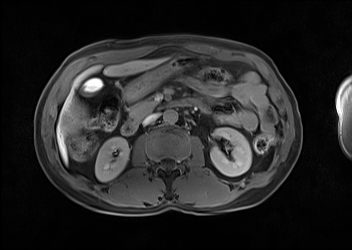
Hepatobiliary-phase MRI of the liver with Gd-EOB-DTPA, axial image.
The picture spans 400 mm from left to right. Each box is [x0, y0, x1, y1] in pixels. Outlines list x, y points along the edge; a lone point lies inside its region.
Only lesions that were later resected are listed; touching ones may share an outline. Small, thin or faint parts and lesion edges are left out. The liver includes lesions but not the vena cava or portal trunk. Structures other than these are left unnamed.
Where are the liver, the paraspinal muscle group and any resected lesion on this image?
The liver lies at outline 164,57 168,57 168,59 138,73 108,76 103,74 102,69 82,81 75,90 75,97 82,107 86,118 81,128 66,138 67,165 65,165 59,151 57,125 63,104 70,93 75,78 95,65 102,65 103,70 108,66 119,65 128,61 154,60. The right paraspinal muscle group occupies outline 137,175 146,175 148,182 158,179 162,183 163,189 161,196 158,195 154,203 142,202 140,205 126,205 114,202 108,197 107,192 112,184. The left paraspinal muscle group occupies outline 190,173 197,173 227,186 229,194 220,202 211,205 193,205 179,202 177,199 179,196 174,194 172,183 177,178 185,178. The liver lesion lies at outline 76,101 83,109 80,119 80,127 74,132 69,132 65,130 62,125 62,116 66,111 66,108, longest diameter 37 mm here, darker than the surrounding parenchyma.